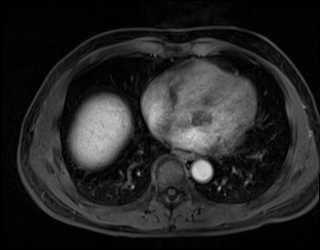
Gd-EOB-DTPA MRI, hepatobiliary phase, before liver resection: 9 axial images, cranial to caudal.
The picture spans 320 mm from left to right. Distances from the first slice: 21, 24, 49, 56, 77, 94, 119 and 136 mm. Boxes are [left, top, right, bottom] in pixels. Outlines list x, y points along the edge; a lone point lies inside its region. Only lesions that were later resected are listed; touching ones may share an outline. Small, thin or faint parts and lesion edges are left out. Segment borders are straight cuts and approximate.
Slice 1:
Cuts segments VII and VIII.
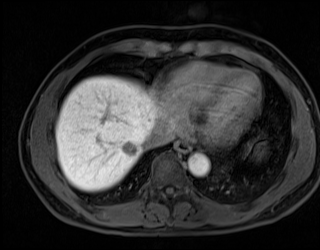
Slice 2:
Cuts segments IV, VII and VIII. Focal liver lesion at [122, 141, 137, 156], in segment VII, measuring 17 mm on this slice, hypointense to the surrounding liver.
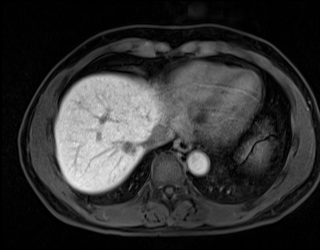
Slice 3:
Cuts segments IV, VII and VIII. Focal liver lesion at [122, 141, 137, 156], located in segment VII, 17 mm across on this slice, hypointense relative to the liver.
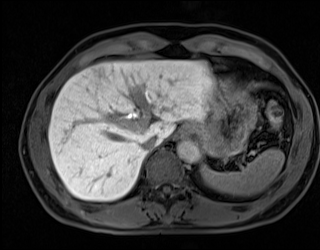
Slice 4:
Cuts segments I, II, IV, V and VI.
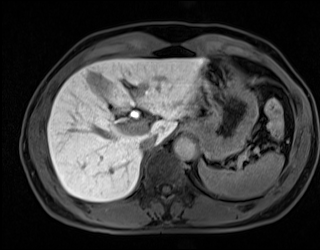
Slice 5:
Cuts segments I, III, IV, V and VI.
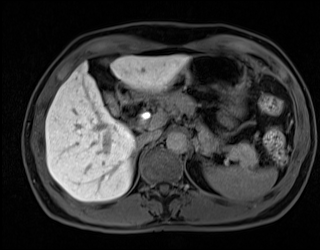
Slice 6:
Cuts segments III, V and VI.
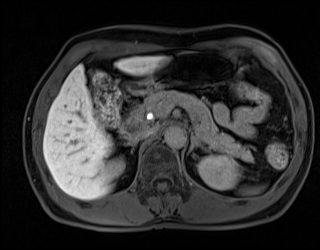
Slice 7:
Cuts segments III, V and VI.
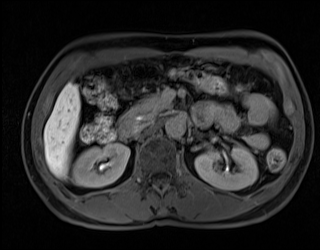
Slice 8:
Cuts segments V and VI.
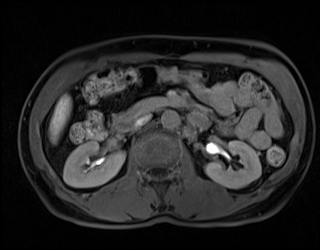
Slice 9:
Cuts the liver.
Overall: focal liver lesion in segment VII, up to 18 mm across; later resected. Pathology result on record: hepatocellular carcinoma. Non-tumoral liver on pathology: fibrosis or cirrhosis.